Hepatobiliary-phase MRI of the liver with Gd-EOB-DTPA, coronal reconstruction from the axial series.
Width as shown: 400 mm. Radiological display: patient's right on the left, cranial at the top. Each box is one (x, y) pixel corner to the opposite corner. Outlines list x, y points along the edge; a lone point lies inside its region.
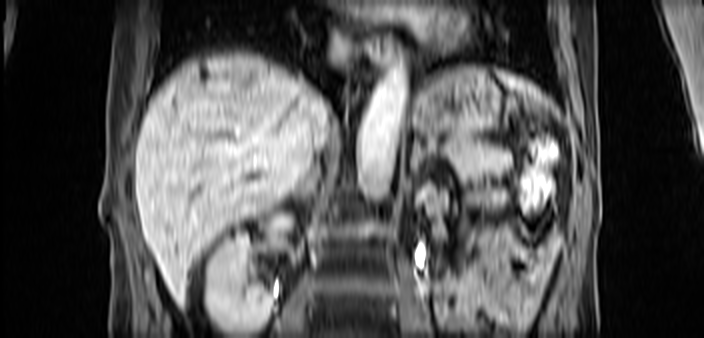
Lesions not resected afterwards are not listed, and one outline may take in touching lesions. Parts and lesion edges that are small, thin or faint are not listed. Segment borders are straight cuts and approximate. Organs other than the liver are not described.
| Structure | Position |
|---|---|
| segment V | outline 137,153 289,153 289,188 281,194 265,194 252,210 236,221 227,221 193,254 185,270 184,305 170,294 154,249 144,236 136,194 |
| segment VI | outline 290,148 311,148 311,157 305,172 299,175 294,184 290,184 |
| segment VII | outline 291,79 298,79 305,85 323,107 323,120 311,147 290,147 |
| segment VIII | outline 203,53 246,53 249,58 272,63 275,69 287,75 289,152 138,152 152,101 180,72 183,63 200,58 |
No lesion that was later resected is cut by this slice.